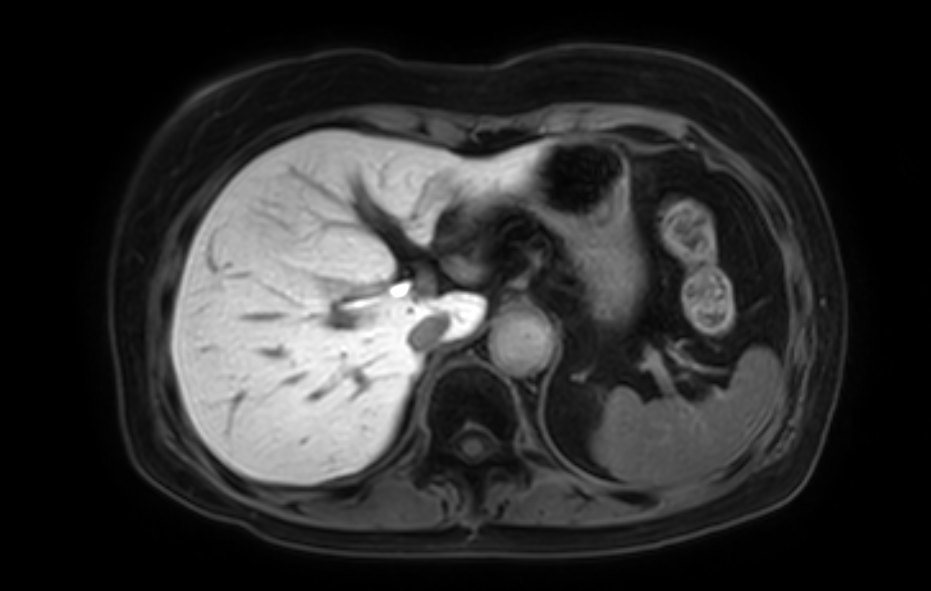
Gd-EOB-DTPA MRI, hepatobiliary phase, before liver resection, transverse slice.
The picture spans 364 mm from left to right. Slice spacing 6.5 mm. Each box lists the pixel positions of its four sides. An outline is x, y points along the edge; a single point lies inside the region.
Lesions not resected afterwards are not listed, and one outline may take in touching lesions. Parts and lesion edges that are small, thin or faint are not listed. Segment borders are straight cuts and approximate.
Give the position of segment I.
Outline (456, 292) (482, 295) (487, 301) (487, 315) (466, 339) (441, 344) (440, 339) (448, 322) (427, 322) (419, 311) (417, 300).
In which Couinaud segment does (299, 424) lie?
Segment VII.
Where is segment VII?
Outline (408, 335) (407, 341) (426, 361) (402, 403) (400, 421) (386, 448) (355, 472) (312, 484) (257, 480) (225, 465) (202, 443) (179, 392).
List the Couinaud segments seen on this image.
Segments I, III, IV, VII and VIII.